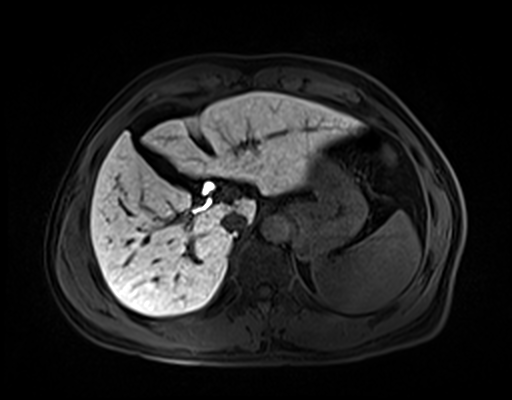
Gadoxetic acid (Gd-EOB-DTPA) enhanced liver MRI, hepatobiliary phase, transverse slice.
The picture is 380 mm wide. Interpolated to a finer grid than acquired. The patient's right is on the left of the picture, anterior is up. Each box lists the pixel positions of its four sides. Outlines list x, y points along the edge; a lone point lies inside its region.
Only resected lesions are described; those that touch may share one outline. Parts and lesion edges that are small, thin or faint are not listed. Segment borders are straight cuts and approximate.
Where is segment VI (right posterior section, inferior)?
Outline (214, 222) (219, 222) (231, 236) (231, 241) (225, 254) (225, 271) (217, 287) (199, 307) (181, 313) (150, 315) (126, 305) (108, 285) (92, 238) (147, 234) (143, 238) (147, 242) (150, 234) (180, 230) (187, 234) (196, 224).
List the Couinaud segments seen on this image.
Segments I, III, IV, V and VI.
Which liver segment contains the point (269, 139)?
Segment III (left lateral section, inferior).
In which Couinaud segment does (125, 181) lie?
Segment V (right anterior section, inferior).
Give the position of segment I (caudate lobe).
Outline (240, 198) (251, 198) (252, 200) (255, 200) (255, 215) (251, 221) (248, 221) (243, 215) (240, 215) (235, 211) (220, 213) (220, 210) (218, 209) (222, 204) (227, 204) (229, 206).
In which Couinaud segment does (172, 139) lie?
Segment IV (left medial section).